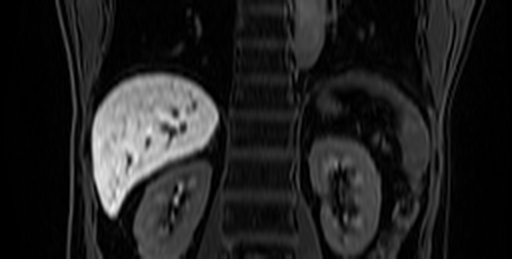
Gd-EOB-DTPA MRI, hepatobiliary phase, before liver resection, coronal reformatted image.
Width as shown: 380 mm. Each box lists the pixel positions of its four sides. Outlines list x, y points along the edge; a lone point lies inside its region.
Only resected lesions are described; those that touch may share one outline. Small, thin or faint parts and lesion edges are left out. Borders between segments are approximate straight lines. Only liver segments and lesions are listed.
Segment VI: (124, 152). Segment VII: (154, 96).
No lesion that was later resected is cut by this slice.